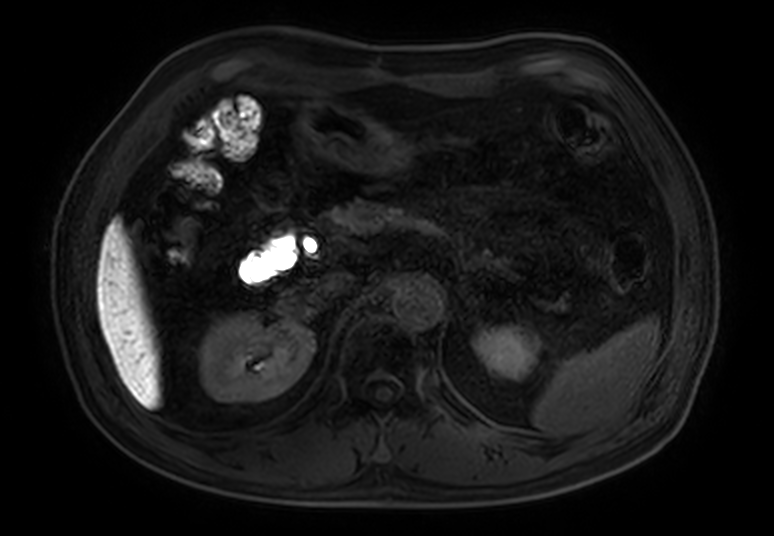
Preoperative liver MRI, hepatobiliary phase (gadoxetate), axial slice.
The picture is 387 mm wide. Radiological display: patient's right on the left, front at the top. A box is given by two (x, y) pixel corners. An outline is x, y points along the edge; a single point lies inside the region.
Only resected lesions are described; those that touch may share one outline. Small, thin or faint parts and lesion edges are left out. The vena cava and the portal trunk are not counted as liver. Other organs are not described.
Liver: outline (116, 218) (125, 222) (131, 244) (131, 293) (155, 364) (155, 397) (149, 405) (136, 403) (126, 391) (116, 375) (100, 327) (98, 266) (106, 230). The spleen is seen at outline (648, 318) (661, 322) (655, 353) (645, 377) (613, 417) (600, 419) (581, 431) (548, 431) (536, 425) (536, 402) (546, 393) (560, 366) (581, 358) (582, 354) (599, 352) (608, 340). The right paraspinal musculature occupies outline (330, 420) (359, 420) (375, 430) (375, 443) (367, 454) (369, 463) (356, 463) (353, 473) (337, 483) (318, 483) (303, 477) (260, 477) (220, 461) (220, 452) (233, 452) (284, 430). The left paraspinal musculature lies at outline (430, 400) (458, 426) (510, 452) (535, 456) (541, 460) (541, 467) (501, 481) (436, 479) (406, 467) (396, 459) (388, 430) (396, 422) (413, 420).